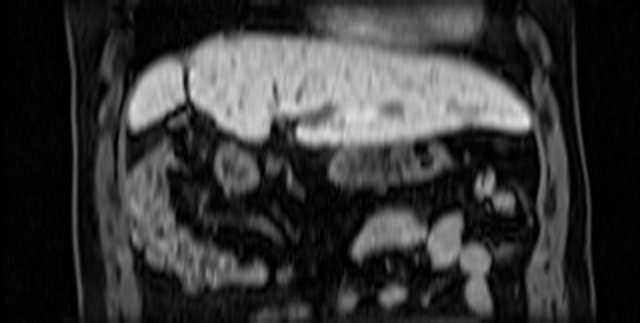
Preoperative liver MRI, hepatobiliary phase (gadoxetate), coronal reformatted image.
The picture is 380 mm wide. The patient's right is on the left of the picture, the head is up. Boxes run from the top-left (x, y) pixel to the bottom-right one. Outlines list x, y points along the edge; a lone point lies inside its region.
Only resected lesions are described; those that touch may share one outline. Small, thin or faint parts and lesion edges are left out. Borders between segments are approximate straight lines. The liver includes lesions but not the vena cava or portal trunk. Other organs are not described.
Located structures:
- Liver: (130, 35) to (529, 145)
This slice passes through no resected lesion.